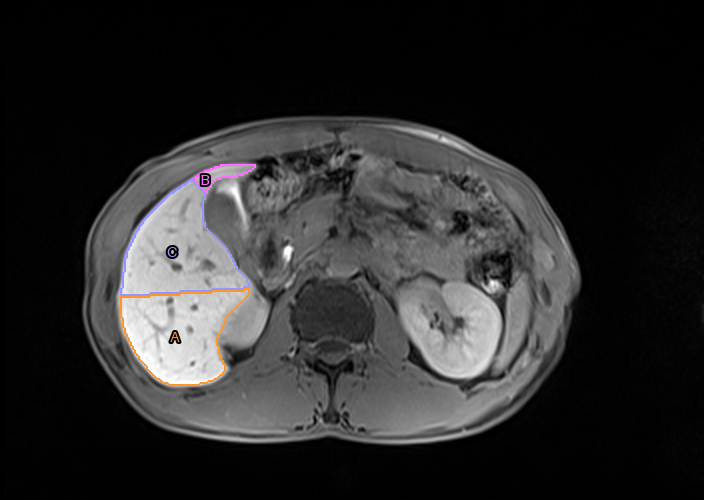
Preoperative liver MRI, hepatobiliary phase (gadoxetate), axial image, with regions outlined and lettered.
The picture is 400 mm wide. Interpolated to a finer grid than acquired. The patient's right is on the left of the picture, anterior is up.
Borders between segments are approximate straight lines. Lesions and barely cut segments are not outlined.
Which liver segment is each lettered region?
A: segment 6
B: segment 4
C: segment 5